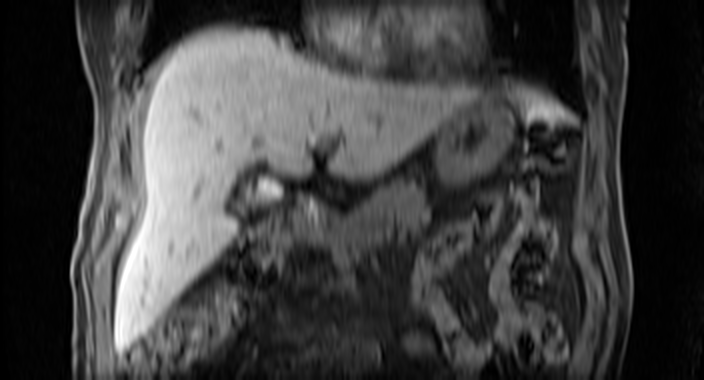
Gadoxetic acid (Gd-EOB-DTPA) enhanced liver MRI, hepatobiliary phase, coronal reformatted image.
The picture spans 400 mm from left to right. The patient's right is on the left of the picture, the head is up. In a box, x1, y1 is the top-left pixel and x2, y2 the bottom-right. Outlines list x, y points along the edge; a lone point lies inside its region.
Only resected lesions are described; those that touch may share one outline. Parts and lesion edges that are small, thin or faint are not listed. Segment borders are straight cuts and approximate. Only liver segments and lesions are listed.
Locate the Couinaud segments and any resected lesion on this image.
Segment II: (403, 113). Segment III lies at (354, 160). Segment IV lies at (287, 102). Segment V is seen at (185, 227). Segment VIII: (187, 114).
No resected lesion lies on this slice.